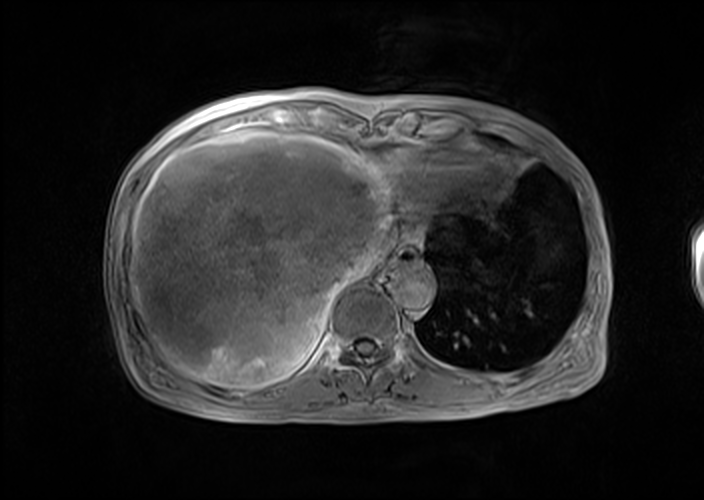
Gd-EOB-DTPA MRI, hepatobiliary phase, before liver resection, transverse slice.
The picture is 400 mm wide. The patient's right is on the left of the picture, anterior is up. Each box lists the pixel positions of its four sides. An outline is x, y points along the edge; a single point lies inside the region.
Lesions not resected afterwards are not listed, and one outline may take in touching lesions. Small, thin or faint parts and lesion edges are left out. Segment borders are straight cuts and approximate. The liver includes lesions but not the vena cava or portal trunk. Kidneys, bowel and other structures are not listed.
Located structures:
- Liver: left=130, top=126, right=389, bottom=387
- Liver lesion: left=140, top=134, right=377, bottom=381; in segment 8 with extension into segments 7 and 4; 151 mm across on this slice; hypointense relative to the liver